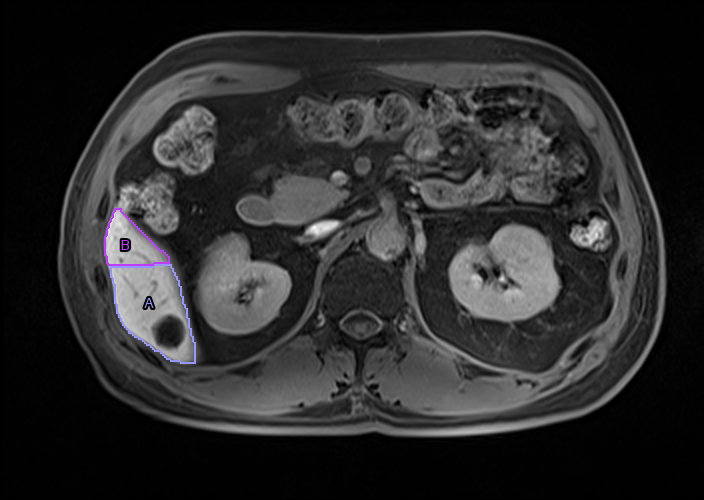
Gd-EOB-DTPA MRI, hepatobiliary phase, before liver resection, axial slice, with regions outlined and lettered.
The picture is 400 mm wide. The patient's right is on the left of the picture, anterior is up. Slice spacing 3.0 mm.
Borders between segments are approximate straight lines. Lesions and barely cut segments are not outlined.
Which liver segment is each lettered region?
A: segment VI
B: segment V